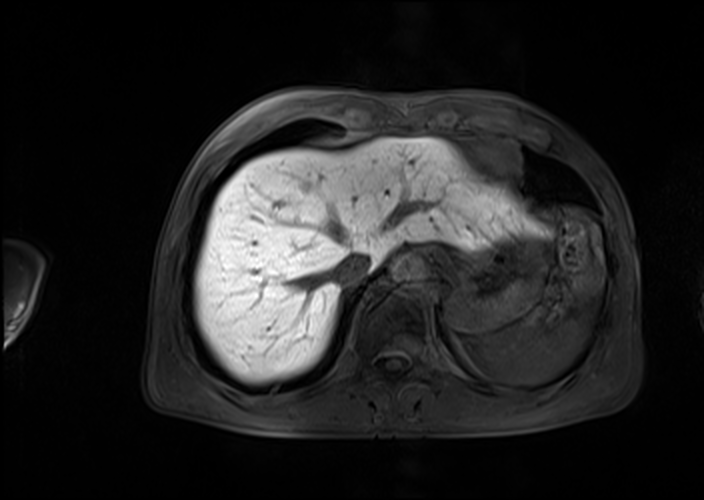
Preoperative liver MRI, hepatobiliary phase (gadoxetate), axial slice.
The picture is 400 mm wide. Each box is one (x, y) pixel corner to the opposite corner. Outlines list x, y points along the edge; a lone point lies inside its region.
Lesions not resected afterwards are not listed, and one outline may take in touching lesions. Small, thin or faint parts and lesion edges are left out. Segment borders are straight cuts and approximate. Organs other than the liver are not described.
Findings:
- Segment I: outline 380,234 391,238 393,247 387,252 383,261 373,270 373,273 368,273 370,258 362,251 362,246 370,238
- Segment II: outline 456,156 482,184 503,190 549,235 536,237 533,233 510,233 477,249 464,249 441,239 402,241 394,245 392,238 382,232
- Segment IV: outline 386,138 435,138 451,146 457,155 379,235 370,237 361,247 258,159 286,150 347,152
- Segment VII: outline 308,282 329,282 339,288 331,333 319,357 301,371 265,381 248,381 230,371 210,345 198,316
- Segment VIII: outline 256,158 361,249 350,251 333,267 306,279 307,283 198,315 196,276 214,206 226,184